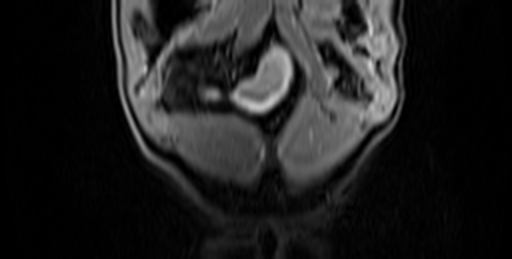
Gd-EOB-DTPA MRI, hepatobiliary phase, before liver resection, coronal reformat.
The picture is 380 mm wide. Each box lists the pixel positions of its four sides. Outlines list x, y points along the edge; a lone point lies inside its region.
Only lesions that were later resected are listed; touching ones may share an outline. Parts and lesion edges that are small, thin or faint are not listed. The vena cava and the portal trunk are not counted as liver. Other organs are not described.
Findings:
- Liver: outline (274, 49) (279, 53) (287, 53) (289, 57) (289, 75) (285, 87) (263, 108) (252, 108) (250, 104) (244, 104) (240, 96) (234, 94) (258, 71) (264, 53) (272, 53)
- Focal liver lesion: outline (264, 53) (287, 53) (289, 67) (275, 95) (269, 96) (261, 104) (252, 104) (244, 96) (234, 94) (258, 71); measuring 50 mm on this slice; darker than the surrounding parenchyma